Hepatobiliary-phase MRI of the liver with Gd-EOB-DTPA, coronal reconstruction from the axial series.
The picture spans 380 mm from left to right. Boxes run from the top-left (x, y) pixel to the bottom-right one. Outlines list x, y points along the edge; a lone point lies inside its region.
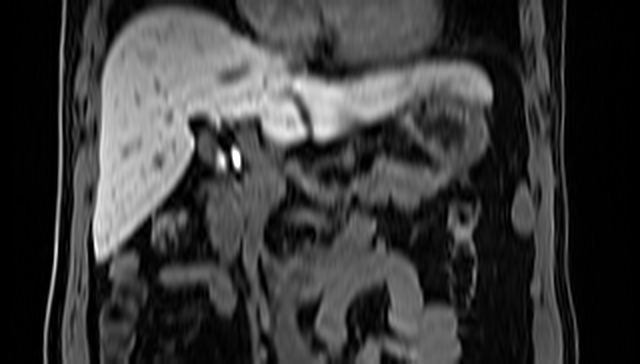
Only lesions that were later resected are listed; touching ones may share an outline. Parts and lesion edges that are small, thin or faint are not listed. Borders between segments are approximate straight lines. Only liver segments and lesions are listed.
Segment I is seen at (281, 121). Segment II: (376, 90). Segment III: (325, 126). Segment IV lies at (259, 74). Segment V is seen at (140, 165). Segment VIII lies at (169, 67).
This slice passes through no resected lesion.